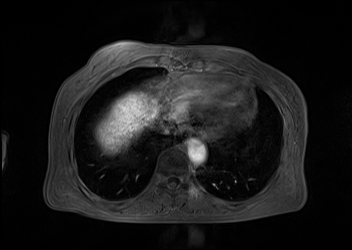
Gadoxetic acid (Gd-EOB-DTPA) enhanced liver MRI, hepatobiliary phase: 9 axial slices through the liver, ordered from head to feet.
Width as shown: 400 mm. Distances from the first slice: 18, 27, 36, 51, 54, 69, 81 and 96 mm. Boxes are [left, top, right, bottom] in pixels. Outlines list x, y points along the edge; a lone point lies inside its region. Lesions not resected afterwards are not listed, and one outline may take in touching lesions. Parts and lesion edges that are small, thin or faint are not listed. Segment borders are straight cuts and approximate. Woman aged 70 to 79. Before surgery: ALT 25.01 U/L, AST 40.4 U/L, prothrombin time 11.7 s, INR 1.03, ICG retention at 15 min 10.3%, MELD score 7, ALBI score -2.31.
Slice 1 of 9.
Shows segments IV, VII and VIII.
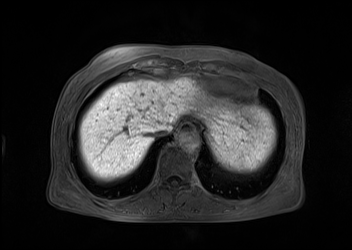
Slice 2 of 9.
Shows segments II, IV, VII and VIII.
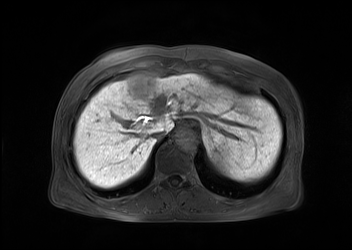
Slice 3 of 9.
Shows segments I, II, IV, VII and VIII. Liver lesion at [125, 73, 159, 102], located in segment IV, 40 mm across on this slice, darker than the surrounding parenchyma.
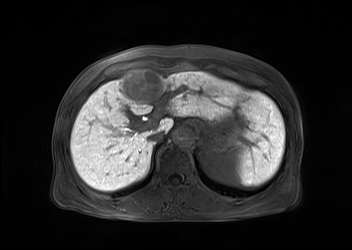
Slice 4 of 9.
Shows segments I, III, IV, V and VI. Liver lesion at [117, 70, 164, 104], in segment IV, 55 mm across on this slice, darker than the surrounding parenchyma.
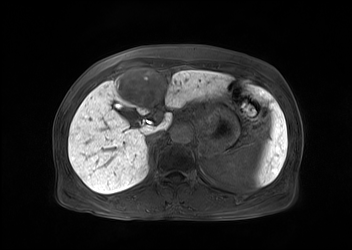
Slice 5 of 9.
Shows segments I, III, IV, V and VI. Liver lesion at [115, 68, 167, 107], lying in segment IV, 61 mm across on this slice, darker than the surrounding parenchyma.
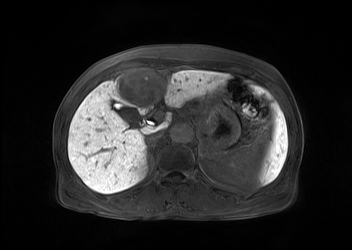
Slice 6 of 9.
Shows segments I, III, IV, V and VI. Liver lesion at [115, 68, 166, 107], in segment IV, 60 mm across on this slice, hypointense to the surrounding liver.
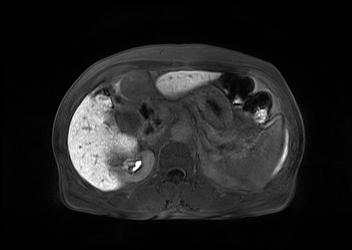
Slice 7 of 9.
Shows the liver. Liver lesion at [115, 70, 148, 101], 40 mm across on this slice.
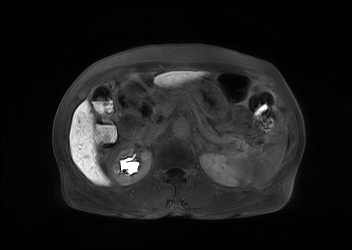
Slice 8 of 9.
Shows segments III, V and VI.
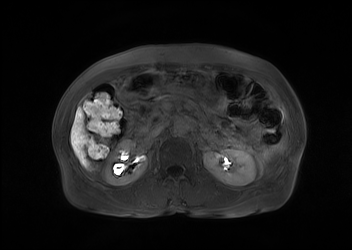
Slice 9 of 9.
Shows the liver.
Summary: liver lesion in segment IV, up to 62 mm across; later resected. Pathology result on record: hepatocellular carcinoma. Non-tumoral liver on pathology: fibrosis or cirrhosis.
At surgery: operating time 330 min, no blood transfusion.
No post-hepatectomy liver failure of grade B or C was recorded.